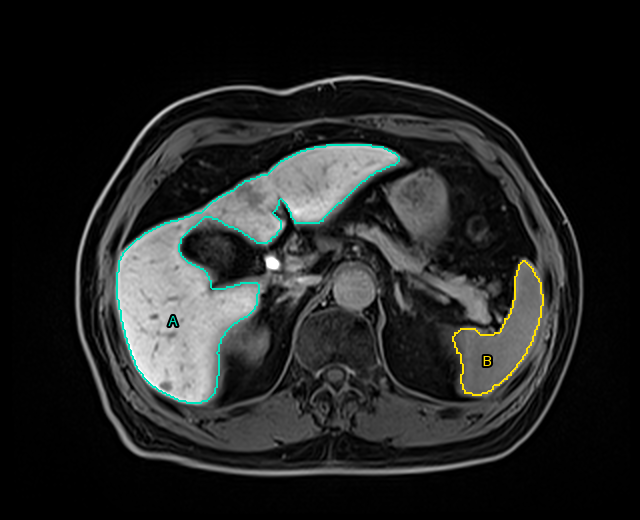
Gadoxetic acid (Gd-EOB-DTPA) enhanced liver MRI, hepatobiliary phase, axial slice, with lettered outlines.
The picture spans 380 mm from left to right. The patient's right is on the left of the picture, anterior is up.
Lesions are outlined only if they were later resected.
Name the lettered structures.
A: liver
B: spleen